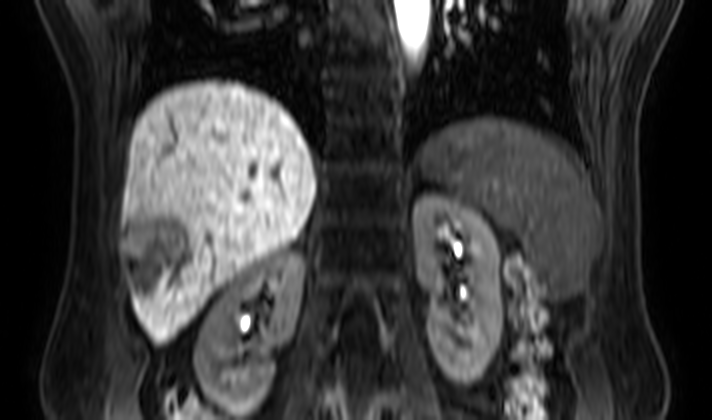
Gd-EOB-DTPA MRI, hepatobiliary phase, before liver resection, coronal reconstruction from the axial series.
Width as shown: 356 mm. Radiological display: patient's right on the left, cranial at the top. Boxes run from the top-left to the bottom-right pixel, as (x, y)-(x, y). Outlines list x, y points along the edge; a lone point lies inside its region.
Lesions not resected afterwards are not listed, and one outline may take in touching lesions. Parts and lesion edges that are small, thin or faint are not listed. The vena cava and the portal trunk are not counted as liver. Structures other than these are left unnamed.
The liver occupies outline (197, 80) (242, 84) (278, 104) (307, 145) (315, 190) (297, 234) (284, 247) (253, 259) (225, 279) (182, 327) (159, 343) (136, 310) (126, 278) (124, 249) (118, 246) (124, 230) (130, 145) (140, 117) (157, 96). The spleen occupies outline (477, 116) (502, 116) (538, 132) (579, 173) (591, 230) (587, 274) (576, 295) (559, 295) (548, 286) (520, 233) (504, 219) (424, 170) (430, 141). The hepatic lesion is seen at outline (137, 208) (170, 208) (185, 225) (187, 250) (193, 253) (190, 263) (163, 269) (161, 282) (150, 299) (141, 299) (132, 286) (132, 273) (122, 254) (124, 225), longest diameter 48 mm here, hypointense relative to the liver.